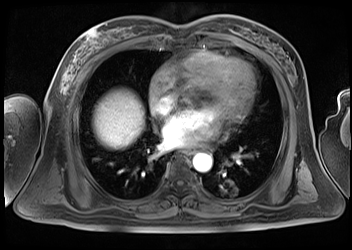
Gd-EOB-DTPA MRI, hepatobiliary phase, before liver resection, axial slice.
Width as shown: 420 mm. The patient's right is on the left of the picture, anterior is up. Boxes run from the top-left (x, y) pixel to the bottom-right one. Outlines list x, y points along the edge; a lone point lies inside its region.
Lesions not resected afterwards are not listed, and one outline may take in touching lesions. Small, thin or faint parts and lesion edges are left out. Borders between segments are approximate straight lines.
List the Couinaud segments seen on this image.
Couinaud segments IV and VIII.
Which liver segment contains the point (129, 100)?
Couinaud segment IV.
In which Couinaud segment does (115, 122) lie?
Couinaud segment VIII.